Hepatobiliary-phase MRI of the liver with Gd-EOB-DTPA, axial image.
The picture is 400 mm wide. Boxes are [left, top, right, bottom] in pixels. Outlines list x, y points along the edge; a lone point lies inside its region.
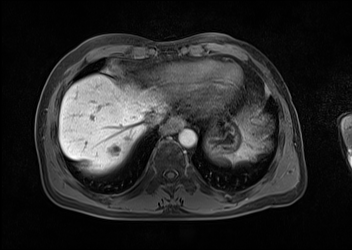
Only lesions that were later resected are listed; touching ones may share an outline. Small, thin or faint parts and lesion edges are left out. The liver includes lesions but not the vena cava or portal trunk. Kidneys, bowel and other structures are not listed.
Anatomy and findings:
- Liver: outline 92,74 103,75 119,88 155,95 166,104 164,111 152,110 144,115 145,120 142,123 144,125 144,129 133,142 127,155 116,167 105,173 98,174 87,173 82,168 80,161 66,155 63,152 59,138 59,114 66,91 74,83
No resected lesion lies on this slice.